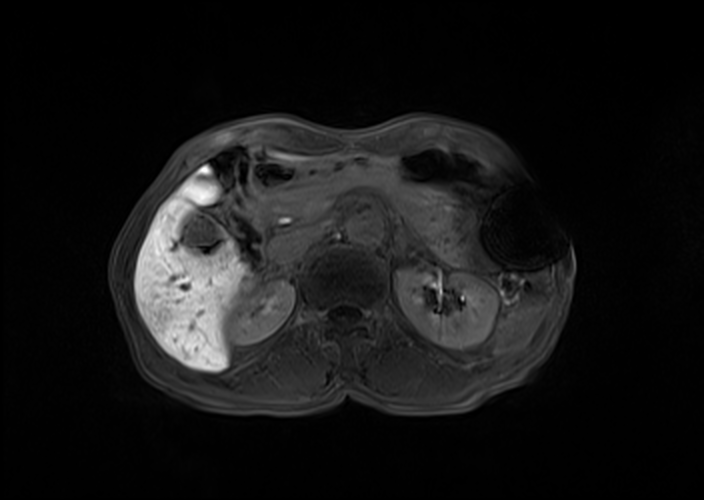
Liver MRI in the hepatobiliary phase after gadoxetic acid, axial slice.
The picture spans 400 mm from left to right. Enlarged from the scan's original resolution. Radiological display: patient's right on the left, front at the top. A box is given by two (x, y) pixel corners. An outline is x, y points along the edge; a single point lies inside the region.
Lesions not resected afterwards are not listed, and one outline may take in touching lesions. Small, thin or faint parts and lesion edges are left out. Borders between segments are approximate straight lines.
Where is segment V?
Outline (170, 196) (181, 198) (193, 208) (181, 220) (183, 243) (205, 256) (224, 242) (233, 240) (241, 273) (136, 295) (134, 280) (140, 250) (156, 210).
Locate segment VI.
Outline (238, 274) (243, 279) (227, 308) (223, 326) (227, 352) (223, 369) (202, 371) (190, 367) (174, 359) (156, 343) (136, 305) (138, 294).
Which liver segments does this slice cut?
Segments V and VI.
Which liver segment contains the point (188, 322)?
Segment VI.
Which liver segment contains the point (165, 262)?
Segment V.